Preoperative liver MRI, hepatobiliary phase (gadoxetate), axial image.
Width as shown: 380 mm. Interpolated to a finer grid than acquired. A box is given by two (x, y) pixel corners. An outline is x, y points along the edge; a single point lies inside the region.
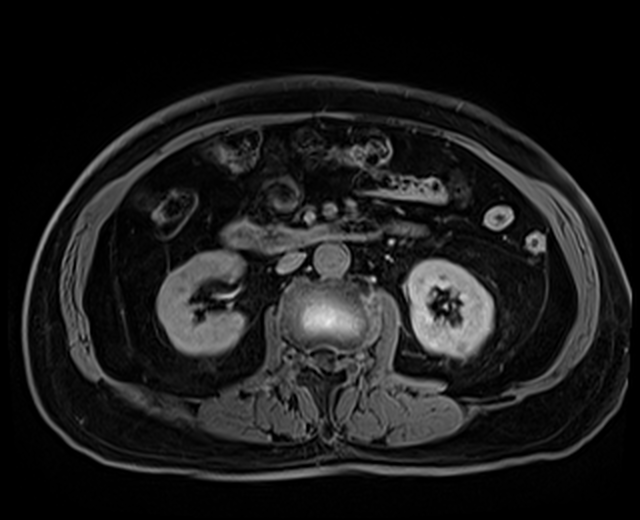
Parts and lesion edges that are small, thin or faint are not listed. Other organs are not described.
Anatomy and findings:
- Right back muscle group (paraspinal): outline (296, 388) (305, 388) (309, 392) (317, 412) (315, 425) (305, 430) (303, 439) (274, 437) (271, 441) (244, 441) (208, 431) (198, 421) (198, 408) (216, 400) (255, 400) (267, 396) (272, 400) (277, 398) (280, 404) (295, 412)
- Left back muscle group (paraspinal): outline (350, 390) (393, 392) (412, 398) (447, 396) (459, 406) (461, 425) (447, 435) (409, 447) (388, 445) (385, 437) (376, 437) (371, 443) (350, 439) (336, 421) (338, 400)